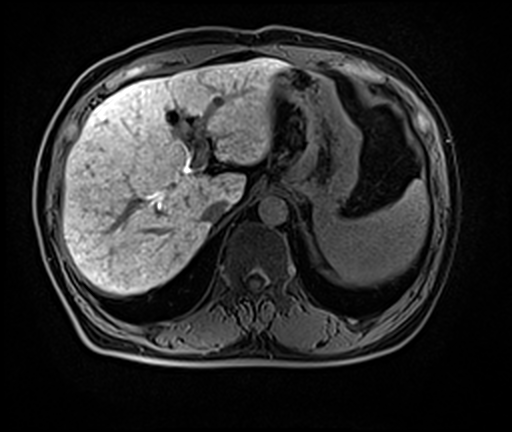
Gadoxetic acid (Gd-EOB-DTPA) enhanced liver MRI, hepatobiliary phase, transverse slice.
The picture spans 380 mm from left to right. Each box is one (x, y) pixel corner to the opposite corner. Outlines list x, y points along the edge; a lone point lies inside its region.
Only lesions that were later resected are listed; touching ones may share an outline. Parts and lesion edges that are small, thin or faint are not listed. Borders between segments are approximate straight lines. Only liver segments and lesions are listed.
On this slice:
- Segment I (caudate lobe): (228, 187)
- Segment III (left lateral section, inferior): (235, 98)
- Segment IV (left medial section): (132, 123)
- Segment VII (right posterior section, superior): (131, 263)
- Segment VIII (right anterior section, superior): (106, 194)
No resected lesion lies on this slice.